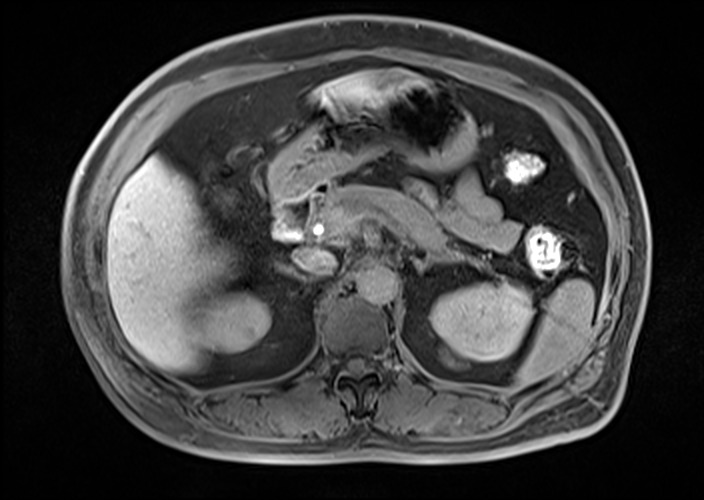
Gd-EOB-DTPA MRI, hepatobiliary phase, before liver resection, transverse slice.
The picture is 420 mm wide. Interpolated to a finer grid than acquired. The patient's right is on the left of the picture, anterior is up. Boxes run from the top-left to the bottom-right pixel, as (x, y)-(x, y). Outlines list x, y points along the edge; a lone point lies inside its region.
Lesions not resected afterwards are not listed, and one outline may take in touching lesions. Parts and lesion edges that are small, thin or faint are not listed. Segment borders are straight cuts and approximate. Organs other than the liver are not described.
S3 lies at (352, 84). S5 lies at (153, 225). S6: (148, 303).
No resected lesion lies on this slice.